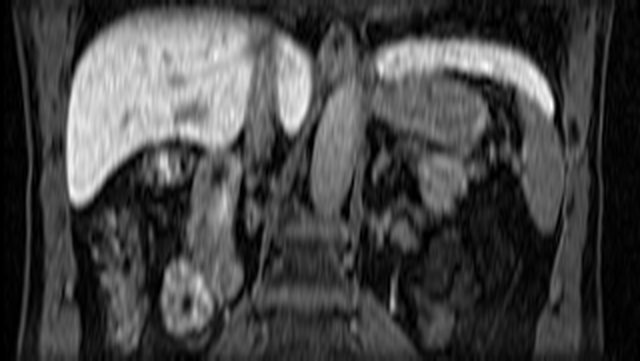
Gadoxetic acid (Gd-EOB-DTPA) enhanced liver MRI, hepatobiliary phase, coronal reformat.
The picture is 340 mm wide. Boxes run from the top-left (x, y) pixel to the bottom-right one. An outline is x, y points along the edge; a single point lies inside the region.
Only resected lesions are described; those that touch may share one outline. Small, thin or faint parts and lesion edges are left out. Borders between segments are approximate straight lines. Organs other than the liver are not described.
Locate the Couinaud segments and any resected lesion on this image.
Segment I lies at (293, 77). Segment II lies at (414, 55). Segment V lies at (96, 142). Segment VIII: (167, 59).